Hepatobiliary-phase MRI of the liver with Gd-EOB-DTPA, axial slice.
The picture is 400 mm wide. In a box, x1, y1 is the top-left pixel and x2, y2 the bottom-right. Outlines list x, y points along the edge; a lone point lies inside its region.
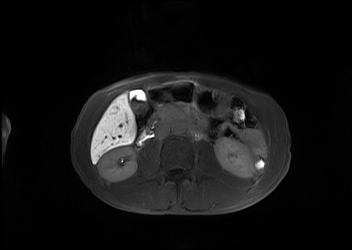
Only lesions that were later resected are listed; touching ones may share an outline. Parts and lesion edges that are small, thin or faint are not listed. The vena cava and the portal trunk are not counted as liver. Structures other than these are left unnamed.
Liver: x1=91 y1=92 x2=137 y2=162. The right paraspinal muscle group (erector spinae) occupies x1=111 y1=183 x2=174 y2=209. Left paraspinal muscle group (erector spinae): x1=180 y1=181 x2=243 y2=209.
This slice passes through no resected lesion.